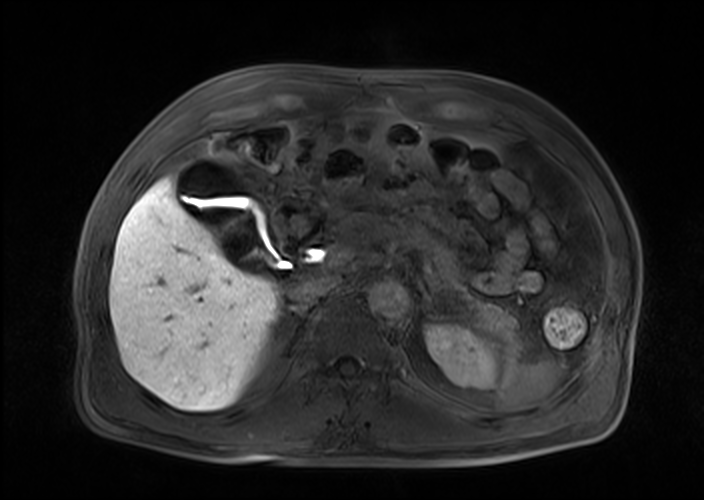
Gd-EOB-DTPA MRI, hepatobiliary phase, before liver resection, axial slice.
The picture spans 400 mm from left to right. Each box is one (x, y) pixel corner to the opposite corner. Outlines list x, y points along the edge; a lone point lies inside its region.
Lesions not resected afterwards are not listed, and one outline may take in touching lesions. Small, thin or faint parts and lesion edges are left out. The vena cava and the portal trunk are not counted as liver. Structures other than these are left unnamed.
On this slice:
- Liver: (110, 180) to (275, 409)
- Spleen: (504, 366) to (553, 403)
No lesion that was later resected is cut by this slice.